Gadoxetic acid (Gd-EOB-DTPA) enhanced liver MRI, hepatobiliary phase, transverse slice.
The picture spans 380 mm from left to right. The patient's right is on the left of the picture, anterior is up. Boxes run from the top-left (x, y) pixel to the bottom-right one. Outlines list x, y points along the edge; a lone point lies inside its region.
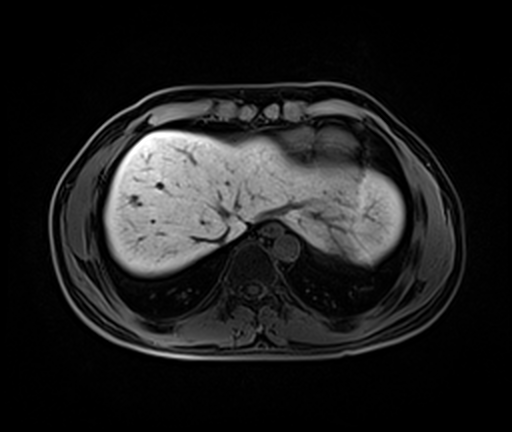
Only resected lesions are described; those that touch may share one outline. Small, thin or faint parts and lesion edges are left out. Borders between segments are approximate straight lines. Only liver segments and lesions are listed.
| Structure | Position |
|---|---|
| S1 | outline 236,218 241,218 243,220 243,223 247,227 245,229 242,229 239,232 239,235 236,235 231,241 226,241 226,236 228,235 228,232 232,229 230,227 230,222 232,220 235,220 |
| S2 | outline 256,136 275,140 300,168 365,168 391,178 403,200 403,223 385,255 377,261 352,261 310,241 283,219 264,219 251,227 241,217 232,219 222,140 243,148 |
| S4 | outline 160,130 181,130 221,138 229,217 134,149 146,136 |
| S7 | outline 108,234 213,238 215,247 171,273 140,275 128,269 112,253 |
| S8 | outline 132,150 139,152 146,160 231,218 229,227 217,237 106,233 102,209 106,192 116,168 122,165 124,158 |
No resected lesion lies on this slice.